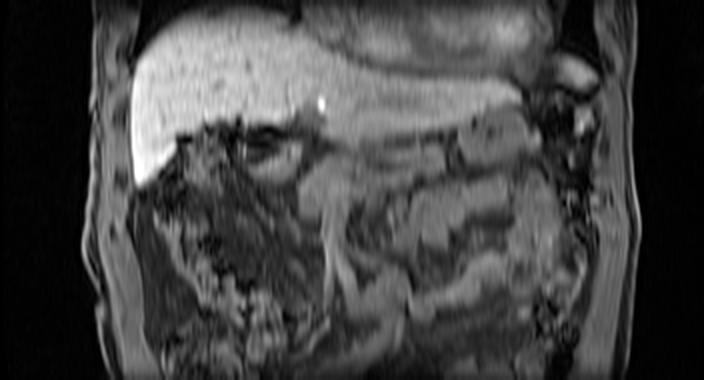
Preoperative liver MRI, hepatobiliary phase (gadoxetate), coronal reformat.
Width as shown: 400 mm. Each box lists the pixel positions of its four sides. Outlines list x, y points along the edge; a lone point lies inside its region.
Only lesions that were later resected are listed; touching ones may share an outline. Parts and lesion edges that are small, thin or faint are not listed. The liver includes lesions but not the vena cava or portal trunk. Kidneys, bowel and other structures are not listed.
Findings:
- Liver: outline (197, 5) (266, 5) (281, 11) (291, 30) (302, 32) (317, 48) (371, 74) (494, 74) (517, 91) (519, 104) (469, 115) (436, 131) (371, 136) (369, 141) (332, 141) (318, 130) (320, 115) (203, 120) (179, 131) (169, 162) (146, 184) (137, 184) (128, 88) (136, 59) (163, 26)
No lesion that was later resected is cut by this slice.